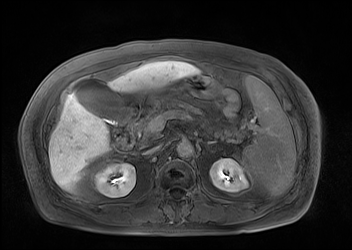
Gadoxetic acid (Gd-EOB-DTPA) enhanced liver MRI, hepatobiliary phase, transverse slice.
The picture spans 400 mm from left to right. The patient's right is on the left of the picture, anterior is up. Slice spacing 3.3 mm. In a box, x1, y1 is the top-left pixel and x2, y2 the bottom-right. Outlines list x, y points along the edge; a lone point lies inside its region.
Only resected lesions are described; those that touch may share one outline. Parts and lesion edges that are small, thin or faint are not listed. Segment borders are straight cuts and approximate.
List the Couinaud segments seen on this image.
Couinaud segments III, V and VI.
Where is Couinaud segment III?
Outline 156,61 179,61 188,63 196,67 200,72 194,76 186,76 171,82 133,91 115,90 108,85 109,82 118,77.
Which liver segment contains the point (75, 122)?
Couinaud segment V.
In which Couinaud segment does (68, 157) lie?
Couinaud segment VI.